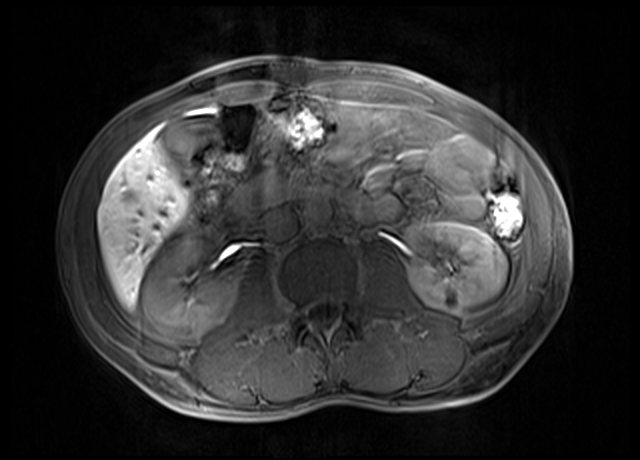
Gd-EOB-DTPA MRI, hepatobiliary phase, before liver resection, transverse slice.
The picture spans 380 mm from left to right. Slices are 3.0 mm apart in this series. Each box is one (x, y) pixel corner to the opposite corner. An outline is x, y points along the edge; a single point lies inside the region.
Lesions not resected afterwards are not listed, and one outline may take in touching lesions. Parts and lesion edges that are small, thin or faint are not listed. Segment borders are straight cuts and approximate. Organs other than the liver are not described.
Segment V lies at outline 148,136 151,136 151,143 169,173 177,174 177,179 191,190 185,217 181,221 162,221 96,215 102,188 114,175 122,158. Segment VI is seen at outline 100,216 181,222 145,260 133,305 122,301 110,277 100,239. Focal liver lesion: outline 130,188 135,188 137,190 139,203 135,207 124,207 122,205 122,194, in segment V, 13 mm across on this slice, darker than the surrounding parenchyma.